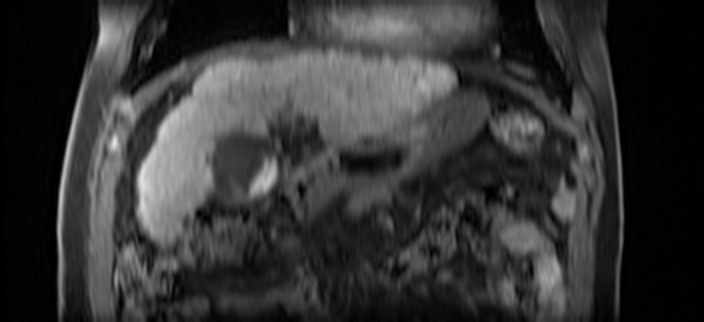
Preoperative liver MRI, hepatobiliary phase (gadoxetate), coronal reformatted image.
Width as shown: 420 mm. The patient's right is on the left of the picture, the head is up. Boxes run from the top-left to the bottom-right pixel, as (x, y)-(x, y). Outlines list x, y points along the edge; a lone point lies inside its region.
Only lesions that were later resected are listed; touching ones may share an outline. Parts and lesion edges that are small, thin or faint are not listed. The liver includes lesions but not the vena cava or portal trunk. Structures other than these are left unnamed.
On this slice:
- Liver: outline (219, 55) (246, 55) (260, 65) (273, 55) (424, 55) (450, 65) (455, 84) (436, 100) (422, 100) (390, 130) (352, 145) (327, 145) (318, 130) (289, 130) (284, 120) (271, 120) (264, 135) (217, 135) (205, 204) (181, 230) (146, 230) (136, 184) (144, 157) (172, 106)
This slice passes through no resected lesion.